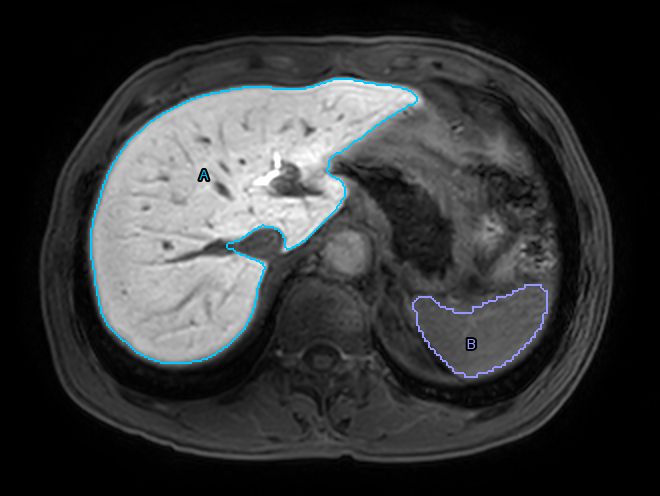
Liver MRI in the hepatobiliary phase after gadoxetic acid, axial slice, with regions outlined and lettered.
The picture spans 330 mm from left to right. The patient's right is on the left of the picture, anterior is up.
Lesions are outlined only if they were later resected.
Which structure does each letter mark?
A: liver
B: spleen